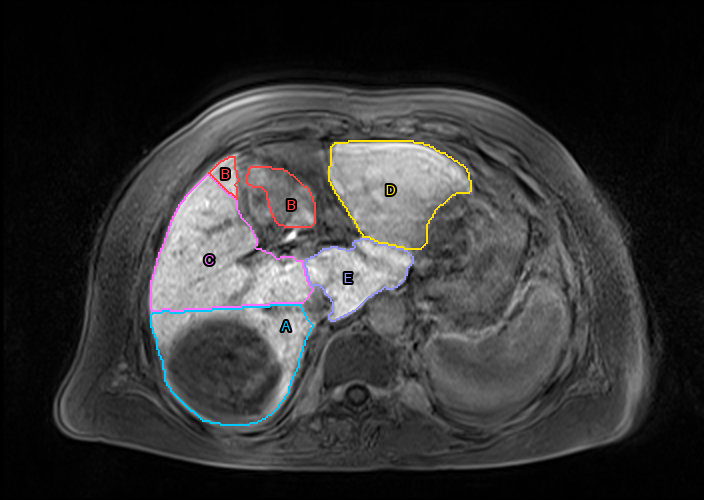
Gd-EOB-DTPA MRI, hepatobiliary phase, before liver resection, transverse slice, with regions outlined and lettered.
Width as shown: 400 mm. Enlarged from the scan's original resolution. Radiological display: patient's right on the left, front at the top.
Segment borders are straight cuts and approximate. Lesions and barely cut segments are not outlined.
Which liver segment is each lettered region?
A: S6
B: S4
C: S5
D: S3
E: S1